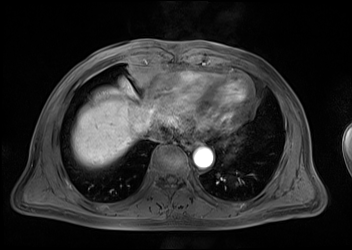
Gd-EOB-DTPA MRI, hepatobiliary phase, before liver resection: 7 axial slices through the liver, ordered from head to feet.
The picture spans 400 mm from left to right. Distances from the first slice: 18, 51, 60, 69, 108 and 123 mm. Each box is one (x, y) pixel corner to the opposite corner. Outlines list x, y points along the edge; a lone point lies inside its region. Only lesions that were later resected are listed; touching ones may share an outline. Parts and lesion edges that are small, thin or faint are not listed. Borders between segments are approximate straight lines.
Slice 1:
Seen here: segments IV, VII and VIII.
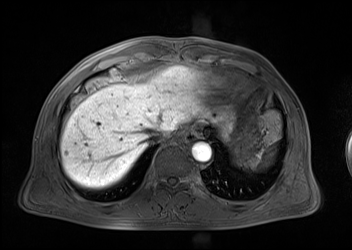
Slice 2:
Seen here: segments II, IV, VII and VIII.
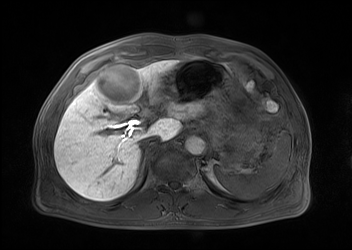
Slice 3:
Seen here: segments I, III, IV, VII and VIII. Hepatic lesion at (96, 65) to (140, 104), located in segment IV, 52 mm across on this slice, darker than the surrounding parenchyma.
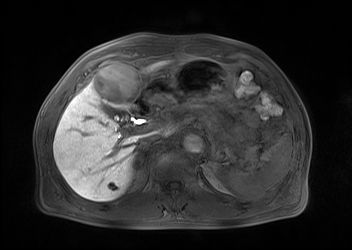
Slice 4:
Seen here: segments III, IV, V and VI. Hepatic lesion at (94, 63) to (141, 103), in segment IV, measuring 56 mm on this slice, hypointense to the surrounding liver.
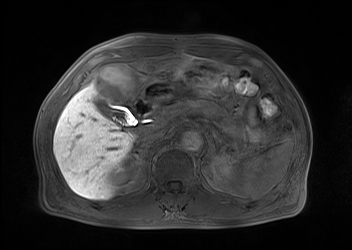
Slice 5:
Seen here: segments IV, V and VI. Hepatic lesion at (94, 64) to (139, 103), lying in segment IV, longest diameter 53 mm here, hypointense relative to the liver.
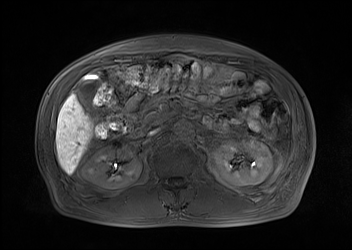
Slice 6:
Seen here: the liver.
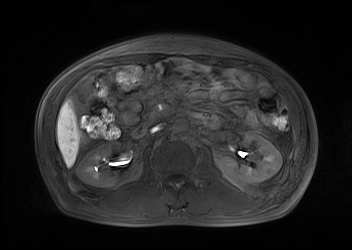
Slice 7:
Seen here: the liver.
Overall: hepatic lesion in segment IV, up to 57 mm across; later resected. Pathology result on record: hepatocellular carcinoma. Non-tumoral liver on pathology: fibrosis or cirrhosis.